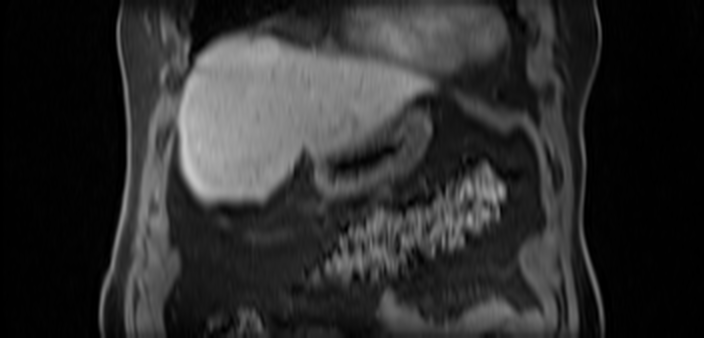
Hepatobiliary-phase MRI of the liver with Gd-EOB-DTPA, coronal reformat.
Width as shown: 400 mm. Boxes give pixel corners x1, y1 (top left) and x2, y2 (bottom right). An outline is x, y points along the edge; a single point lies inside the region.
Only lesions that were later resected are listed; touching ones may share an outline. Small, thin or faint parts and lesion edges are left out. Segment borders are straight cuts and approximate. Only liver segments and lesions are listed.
{"segment II": "outline 345,63 384,63 387,69 420,74 427,80 429,88 421,89 412,99 407,99 394,115 314,115 318,104 316,96", "segment III": "outline 311,116 386,116 387,120 340,152 302,152 302,133 310,125", "segment IV": "outline 233,32 274,37 281,48 303,48 345,62 315,96 299,157 273,194 266,200 203,205 198,133 214,122 210,110 198,107 214,88 220,67 216,59 222,56 204,48", "segment V": "outline 182,143 197,143 195,151 203,165 203,178 199,180 197,189 191,189 188,180 184,178 180,162 182,154 178,151", "segment VIII": "outline 203,52 221,54 215,59 219,67 213,88 207,91 207,98 201,99 197,107 199,111 211,112 213,125 197,133 197,142 181,142 178,107 182,104 190,70 194,67 198,54"}
No lesion that was later resected is cut by this slice.